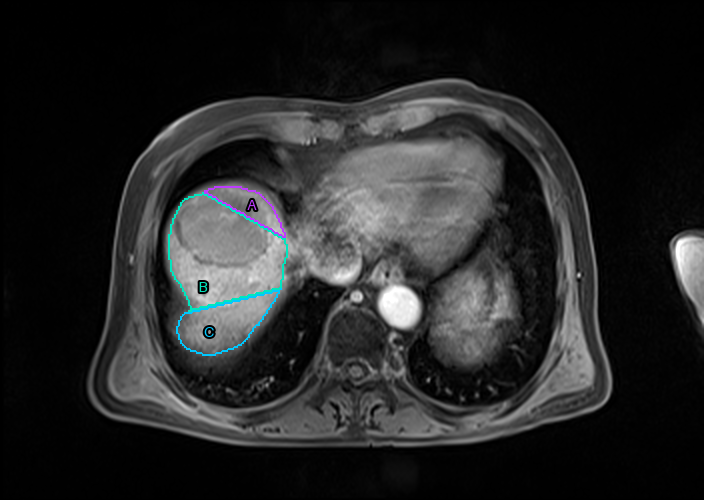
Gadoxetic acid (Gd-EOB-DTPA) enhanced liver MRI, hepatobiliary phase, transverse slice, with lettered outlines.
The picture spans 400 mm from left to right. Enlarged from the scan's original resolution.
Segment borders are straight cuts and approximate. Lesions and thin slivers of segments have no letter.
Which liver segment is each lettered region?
A: segment IV
B: segment VIII
C: segment VII